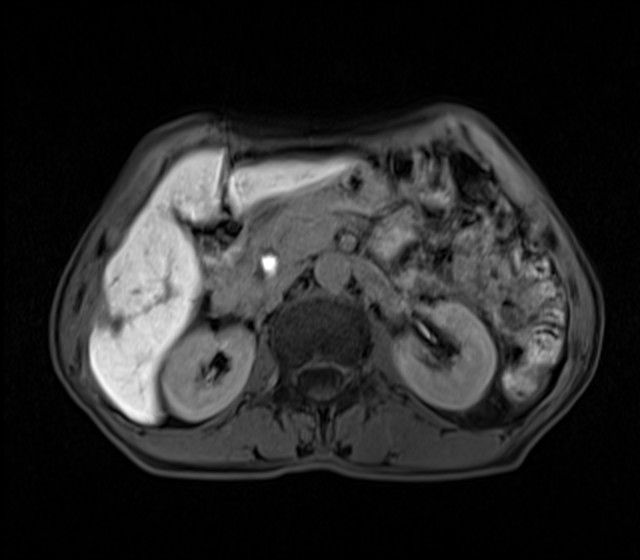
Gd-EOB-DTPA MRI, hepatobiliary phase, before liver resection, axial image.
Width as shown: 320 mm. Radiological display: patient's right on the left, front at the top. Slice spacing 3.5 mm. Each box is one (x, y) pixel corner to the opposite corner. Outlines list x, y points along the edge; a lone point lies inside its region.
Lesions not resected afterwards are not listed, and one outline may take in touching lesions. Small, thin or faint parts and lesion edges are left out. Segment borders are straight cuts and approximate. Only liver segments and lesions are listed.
{"segment III": "outline 336,154 353,154 357,163 303,191 256,203 241,213 230,205 228,180 238,166 253,166 266,160 323,160", "segment IV": "(158, 148) to (223, 219)", "segment V": "(100, 192) to (199, 295)", "segment VI": "(90, 292) to (199, 425)", "lesion": "outline 102,286 109,300 109,313 113,316 116,312 121,312 125,316 125,327 117,341 110,337 109,329 105,333 98,333 92,327 94,302; located in segment VI; longest diameter 28 mm here; darker than the surrounding parenchyma"}